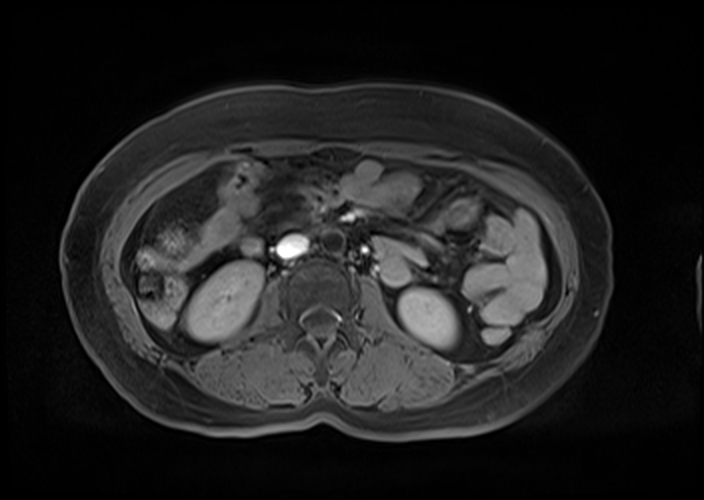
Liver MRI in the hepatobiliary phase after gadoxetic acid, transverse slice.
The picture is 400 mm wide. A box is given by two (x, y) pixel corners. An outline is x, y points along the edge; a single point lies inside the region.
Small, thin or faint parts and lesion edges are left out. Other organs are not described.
The right paraspinal musculature occupies outline (260, 344) (270, 348) (277, 346) (284, 354) (303, 354) (313, 364) (311, 381) (303, 388) (301, 401) (261, 405) (238, 403) (210, 391) (198, 379) (196, 366) (202, 358) (210, 354) (249, 352). The left paraspinal musculature is seen at outline (382, 344) (445, 362) (453, 372) (451, 387) (441, 397) (417, 405) (348, 403) (344, 388) (332, 373) (334, 356) (340, 350) (353, 350) (359, 358) (368, 346) (379, 348).